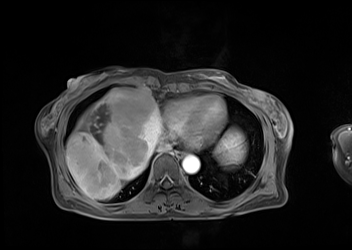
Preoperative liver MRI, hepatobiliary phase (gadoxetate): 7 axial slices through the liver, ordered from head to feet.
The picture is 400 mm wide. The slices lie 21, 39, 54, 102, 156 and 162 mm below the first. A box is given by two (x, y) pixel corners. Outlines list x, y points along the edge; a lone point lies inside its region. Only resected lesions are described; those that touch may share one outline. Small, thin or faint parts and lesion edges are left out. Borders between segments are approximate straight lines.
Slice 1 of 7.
Shows segments VII and VIII. Liver lesion at (67, 88)-(157, 199), in segments VII and VIII, 135 mm across on this slice.
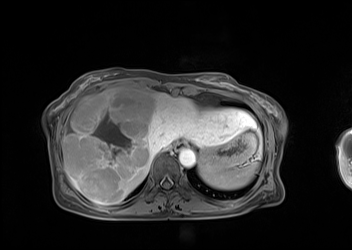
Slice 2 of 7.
Shows segments II, IV, VII and VIII. Liver lesion at (63, 88)-(158, 202), in segments VII and VIII, measuring 140 mm on this slice.
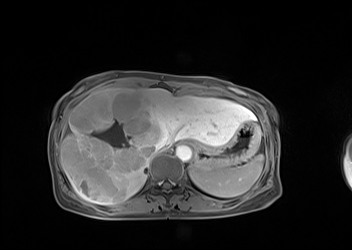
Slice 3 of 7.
Shows segments II, IV, VII and VIII. Liver lesion at (61, 86)-(162, 203), lying in segments VII and VIII, 140 mm across on this slice.
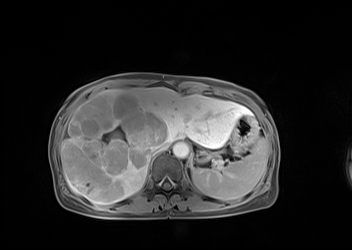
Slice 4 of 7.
Shows segments I, II, IV, VII and VIII. Liver lesion at (60, 89)-(169, 205), in segments VII and VIII, longest diameter 139 mm here.
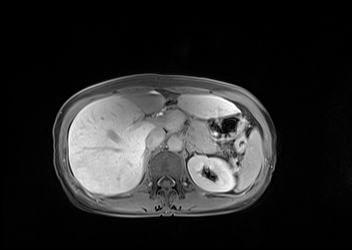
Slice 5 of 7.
Shows segments I, III, V and VI.
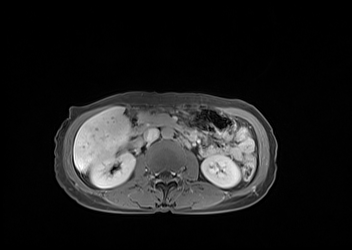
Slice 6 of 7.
Shows segments V and VI.
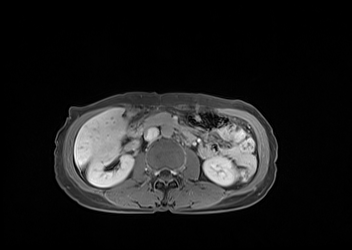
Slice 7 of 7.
Shows the liver.
Summary: liver lesion in segments VII and VIII, up to 141 mm across; later resected. Pathology result on record: hepatocellular carcinoma. Pathology of the surrounding liver: fibrosis or cirrhosis.